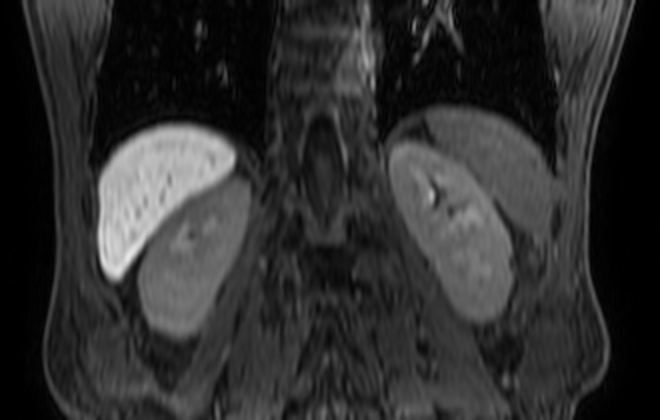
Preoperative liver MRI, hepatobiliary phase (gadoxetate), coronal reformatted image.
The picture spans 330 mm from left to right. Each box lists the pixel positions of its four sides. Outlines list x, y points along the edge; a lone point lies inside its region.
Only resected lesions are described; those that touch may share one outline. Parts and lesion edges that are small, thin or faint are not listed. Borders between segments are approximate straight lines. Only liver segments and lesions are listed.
Couinaud segment VI lies at (130, 210). Couinaud segment VII lies at (177, 152).
This slice passes through no resected lesion.